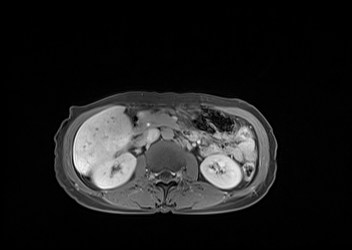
Gadoxetic acid (Gd-EOB-DTPA) enhanced liver MRI, hepatobiliary phase, axial slice.
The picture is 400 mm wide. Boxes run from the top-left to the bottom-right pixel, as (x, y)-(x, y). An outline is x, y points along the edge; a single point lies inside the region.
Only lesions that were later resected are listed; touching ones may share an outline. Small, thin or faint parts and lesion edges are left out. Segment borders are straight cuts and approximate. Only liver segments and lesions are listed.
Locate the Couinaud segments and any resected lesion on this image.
Segment 5: outline (115, 106) (123, 108) (123, 113) (127, 117) (130, 125) (129, 141) (123, 147) (78, 132) (81, 126) (88, 119). Segment 6 lies at outline (77, 133) (122, 147) (122, 148) (94, 165) (86, 174) (81, 174) (77, 170) (73, 160) (73, 146).
No resected lesion lies on this slice.